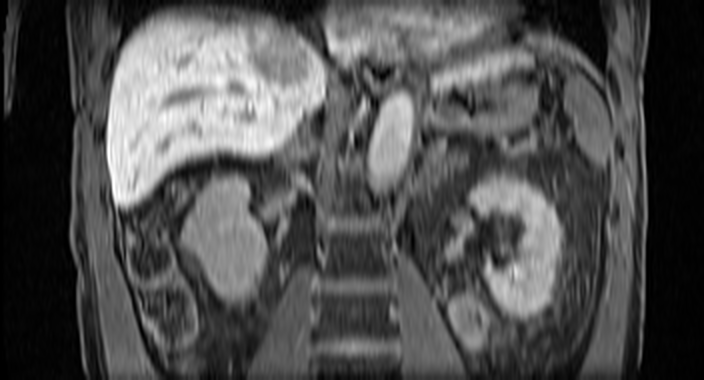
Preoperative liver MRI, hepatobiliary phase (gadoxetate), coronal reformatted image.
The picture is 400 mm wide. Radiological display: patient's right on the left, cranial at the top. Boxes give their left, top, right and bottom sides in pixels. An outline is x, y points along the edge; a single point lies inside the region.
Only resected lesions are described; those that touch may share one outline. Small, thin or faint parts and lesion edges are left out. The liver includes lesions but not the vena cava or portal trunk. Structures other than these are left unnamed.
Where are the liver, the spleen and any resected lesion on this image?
The liver occupies box left=106, top=5, right=323, bottom=210 and outline (493, 53) (530, 53) (531, 67) (512, 68) (511, 72) (504, 78) (499, 78) (497, 83) (469, 83) (466, 89) (451, 89) (448, 94) (432, 93) (436, 88) (432, 83) (435, 74) (450, 74) (452, 69) (466, 69) (475, 58) (490, 58). The spleen occupies left=568, top=79, right=607, bottom=157. The focal liver lesion lies at left=252, top=32, right=309, bottom=89, 37 mm across on this slice, hypointense to the surrounding liver.